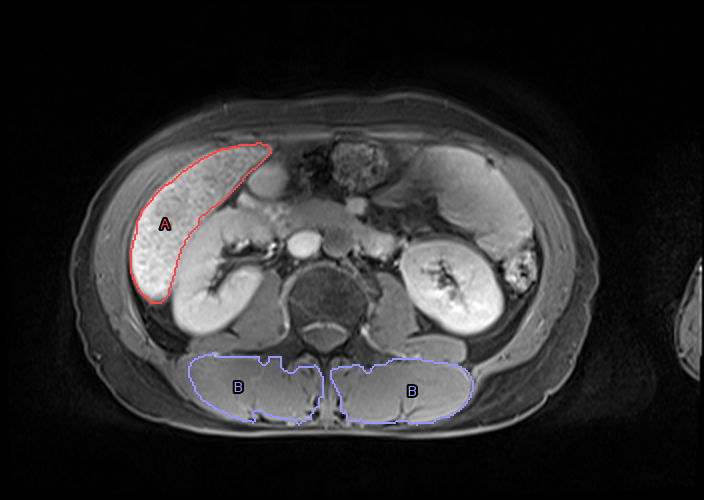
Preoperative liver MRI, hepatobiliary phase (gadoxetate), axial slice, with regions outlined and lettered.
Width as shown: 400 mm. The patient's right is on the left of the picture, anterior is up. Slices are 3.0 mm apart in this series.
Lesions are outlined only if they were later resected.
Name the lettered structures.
A: liver
B: paraspinal muscle group (erector spinae)